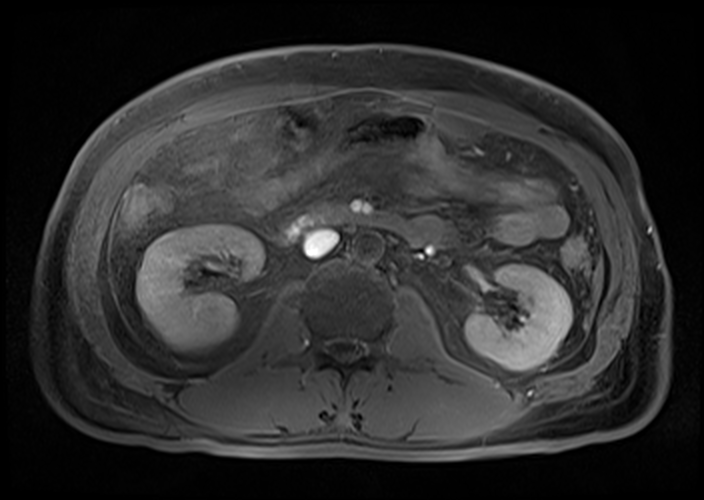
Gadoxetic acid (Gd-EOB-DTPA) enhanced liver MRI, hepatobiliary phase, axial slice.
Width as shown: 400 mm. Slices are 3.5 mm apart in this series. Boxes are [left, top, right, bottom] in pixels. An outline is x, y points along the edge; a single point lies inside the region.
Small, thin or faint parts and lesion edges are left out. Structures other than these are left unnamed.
{"right paraspinal muscle group (erector spinae)": "outline 276,370 327,370 333,376 339,403 335,402 331,415 324,413 321,416 321,429 311,433 292,433 287,429 277,433 234,431 208,423 184,403 184,394 196,386 247,380 273,374", "left paraspinal muscle group (erector spinae)": "outline 364,372 427,376 454,386 501,388 509,394 509,415 501,425 483,433 429,439 376,437 364,429 360,408 352,401 354,380"}